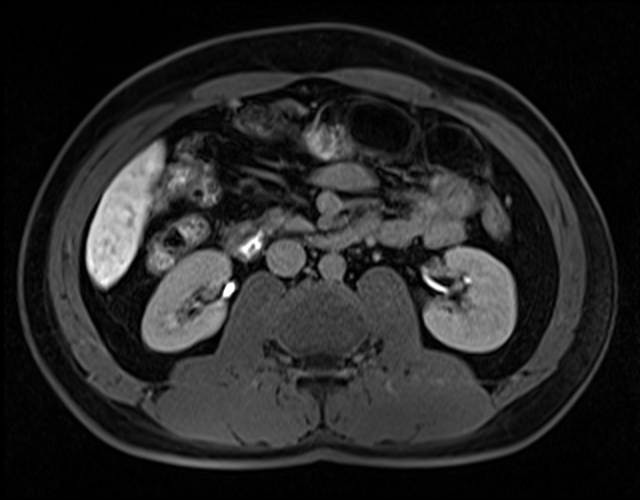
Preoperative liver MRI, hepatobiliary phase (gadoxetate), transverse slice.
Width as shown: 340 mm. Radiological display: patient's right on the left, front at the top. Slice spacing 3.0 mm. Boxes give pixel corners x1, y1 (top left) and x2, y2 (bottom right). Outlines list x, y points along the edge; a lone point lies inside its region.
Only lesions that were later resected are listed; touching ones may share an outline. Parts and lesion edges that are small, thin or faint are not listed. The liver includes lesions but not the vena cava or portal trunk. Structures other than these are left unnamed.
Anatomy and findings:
- Liver: outline 152,144 161,146 163,157 159,171 147,188 147,207 133,257 117,279 102,285 94,279 86,261 88,234 96,210 114,178
- Right paraspinal musculature: x1=158 y1=372 x2=313 y2=445
- Left paraspinal musculature: x1=332 y1=374 x2=489 y2=443
No resected lesion lies on this slice.